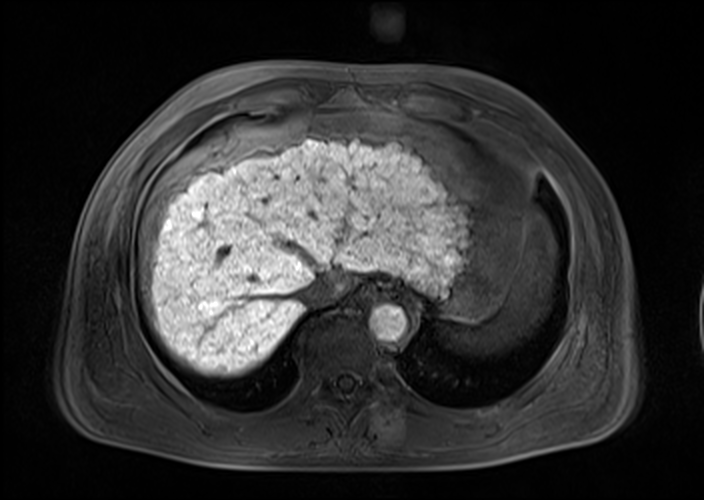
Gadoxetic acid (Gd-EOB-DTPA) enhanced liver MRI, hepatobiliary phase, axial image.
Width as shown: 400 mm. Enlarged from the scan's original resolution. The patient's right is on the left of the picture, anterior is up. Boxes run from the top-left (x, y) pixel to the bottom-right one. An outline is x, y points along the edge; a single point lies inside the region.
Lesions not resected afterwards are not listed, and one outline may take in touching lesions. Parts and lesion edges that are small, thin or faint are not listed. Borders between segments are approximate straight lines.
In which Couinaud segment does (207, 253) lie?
Segment VIII.
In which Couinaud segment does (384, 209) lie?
Segment II.
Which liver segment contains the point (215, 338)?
Segment VII.
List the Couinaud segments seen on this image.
Segments II, IV, VII and VIII.